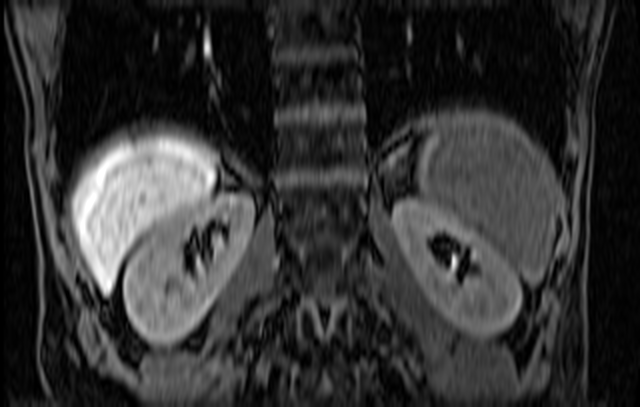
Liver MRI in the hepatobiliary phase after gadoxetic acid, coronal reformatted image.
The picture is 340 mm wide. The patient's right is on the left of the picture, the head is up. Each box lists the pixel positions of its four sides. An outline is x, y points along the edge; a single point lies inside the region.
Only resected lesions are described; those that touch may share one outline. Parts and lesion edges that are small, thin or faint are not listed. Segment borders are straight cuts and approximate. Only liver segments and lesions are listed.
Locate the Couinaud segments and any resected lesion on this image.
Segment VI: outline (91, 169) (215, 171) (209, 202) (189, 202) (186, 208) (177, 208) (174, 214) (155, 219) (133, 238) (119, 261) (106, 299) (88, 264) (76, 221) (70, 213) (80, 176). Segment VII lies at left=92, top=130, right=213, bottom=169.